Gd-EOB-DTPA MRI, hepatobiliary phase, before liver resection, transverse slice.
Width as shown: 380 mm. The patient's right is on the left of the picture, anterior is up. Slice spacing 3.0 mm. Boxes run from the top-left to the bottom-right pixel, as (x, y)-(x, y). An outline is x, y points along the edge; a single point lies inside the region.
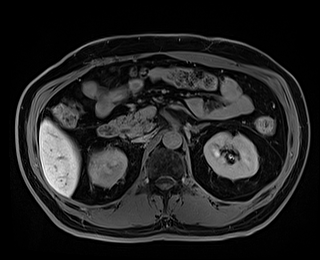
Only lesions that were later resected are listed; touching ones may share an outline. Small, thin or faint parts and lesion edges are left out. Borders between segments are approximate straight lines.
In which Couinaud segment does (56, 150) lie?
Segment 5.
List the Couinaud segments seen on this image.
Segments 5 and 6.
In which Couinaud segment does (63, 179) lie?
Segment 6.